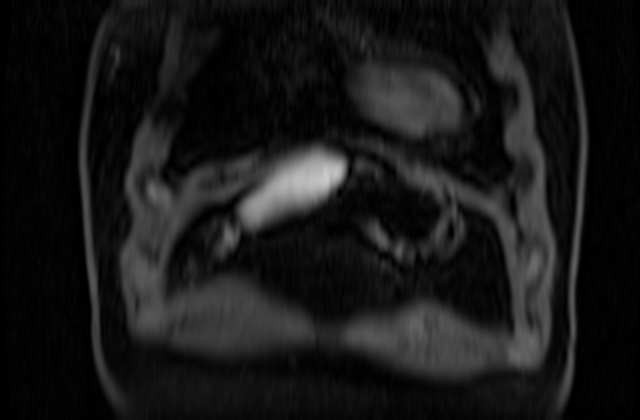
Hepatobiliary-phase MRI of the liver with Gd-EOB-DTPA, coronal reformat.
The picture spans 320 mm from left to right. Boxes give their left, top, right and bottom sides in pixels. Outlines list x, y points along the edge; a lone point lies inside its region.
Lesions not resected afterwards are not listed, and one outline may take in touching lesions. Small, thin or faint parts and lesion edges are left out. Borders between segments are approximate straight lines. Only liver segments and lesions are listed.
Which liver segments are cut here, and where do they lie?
Segment II (left lateral section, superior) lies at left=258, top=154, right=343, bottom=196. Segment III (left lateral section, inferior) is seen at left=244, top=196, right=313, bottom=223.
No lesion that was later resected is cut by this slice.